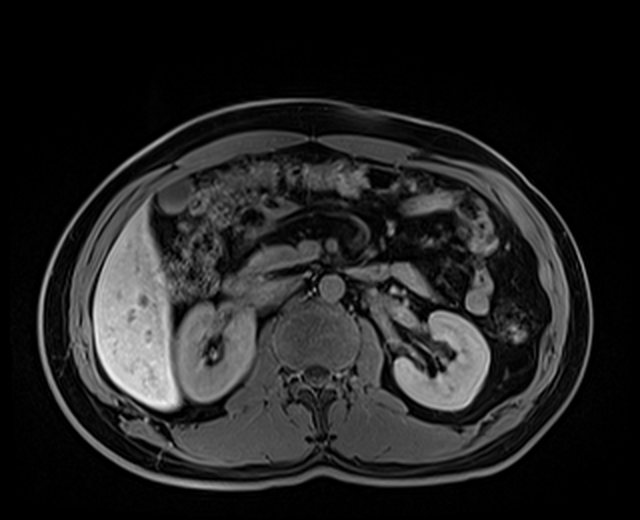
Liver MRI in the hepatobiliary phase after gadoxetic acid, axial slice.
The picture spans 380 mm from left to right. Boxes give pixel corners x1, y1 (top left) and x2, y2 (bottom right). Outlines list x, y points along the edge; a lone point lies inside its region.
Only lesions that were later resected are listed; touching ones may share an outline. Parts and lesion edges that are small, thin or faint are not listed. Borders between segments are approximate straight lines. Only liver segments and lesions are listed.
Anatomy and findings:
- Segment V (right anterior section, inferior): x1=94 y1=208 x2=167 y2=323
- Segment VI (right posterior section, inferior): x1=94 y1=316 x2=177 y2=409